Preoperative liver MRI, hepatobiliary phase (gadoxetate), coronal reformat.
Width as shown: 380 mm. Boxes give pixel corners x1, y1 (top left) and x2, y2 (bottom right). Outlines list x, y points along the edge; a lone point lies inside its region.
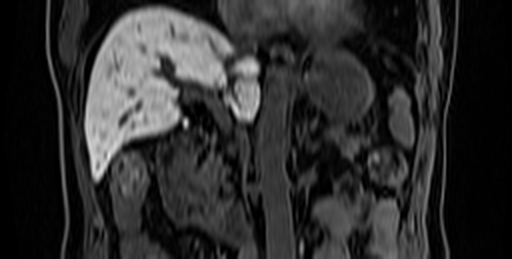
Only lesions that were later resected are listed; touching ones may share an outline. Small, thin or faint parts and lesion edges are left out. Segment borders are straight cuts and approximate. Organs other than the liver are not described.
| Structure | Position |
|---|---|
| segment I | outline 240,69 249,69 259,86 259,104 253,120 240,120 234,112 234,82 |
| segment II | outline 242,61 255,61 257,65 257,75 255,76 249,68 240,68 238,72 238,65 240,65 |
| segment V | outline 90,81 175,81 175,104 181,110 175,124 164,133 154,133 152,137 134,137 132,141 120,145 111,154 97,180 90,164 90,150 84,124 |
| segment VIII | outline 147,4 164,4 167,8 176,8 186,16 194,16 196,20 210,24 227,41 225,79 90,80 94,61 112,25 131,8 144,8 |